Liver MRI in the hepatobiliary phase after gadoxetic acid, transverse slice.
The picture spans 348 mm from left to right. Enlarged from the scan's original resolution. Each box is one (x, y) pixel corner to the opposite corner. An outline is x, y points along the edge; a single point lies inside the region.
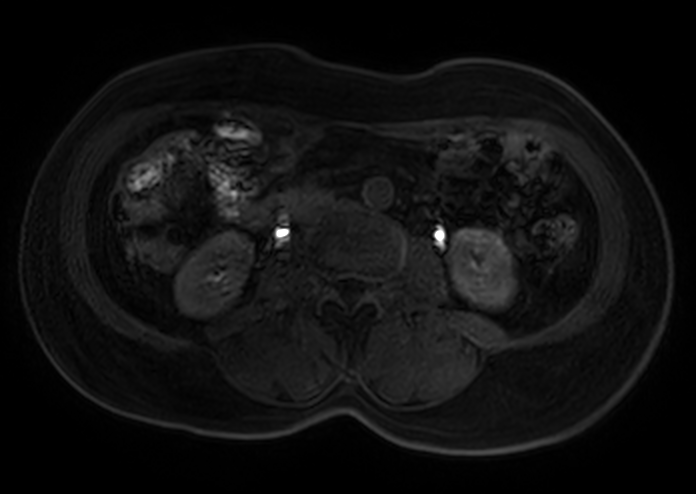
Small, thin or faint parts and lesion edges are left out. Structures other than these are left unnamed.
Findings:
- Right paraspinal muscle group: (222, 308) to (337, 399)
- Left paraspinal muscle group: (362, 314) to (475, 403)